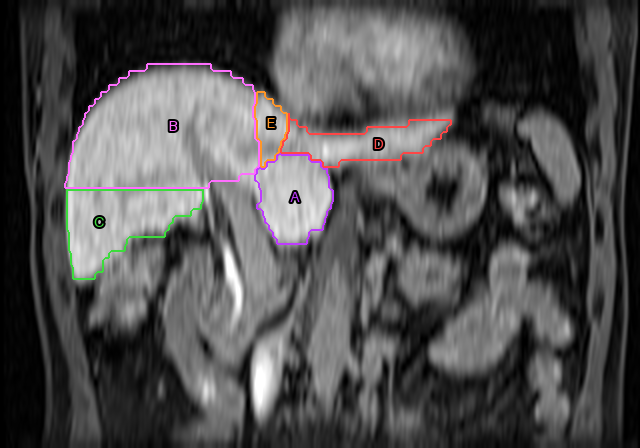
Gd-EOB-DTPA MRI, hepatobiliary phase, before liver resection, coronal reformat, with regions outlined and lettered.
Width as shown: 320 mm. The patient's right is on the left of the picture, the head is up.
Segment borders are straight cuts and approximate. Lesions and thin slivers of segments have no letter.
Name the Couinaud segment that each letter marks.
A: segment 1
B: segment 8
C: segment 5
D: segment 2
E: segment 4